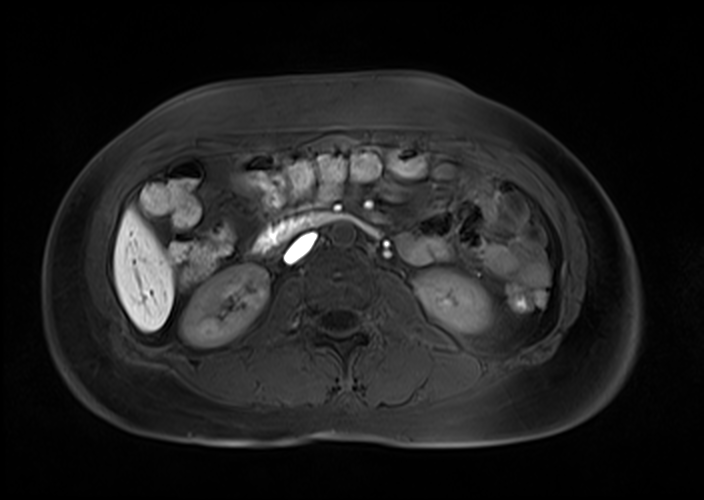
Preoperative liver MRI, hepatobiliary phase (gadoxetate), transverse slice.
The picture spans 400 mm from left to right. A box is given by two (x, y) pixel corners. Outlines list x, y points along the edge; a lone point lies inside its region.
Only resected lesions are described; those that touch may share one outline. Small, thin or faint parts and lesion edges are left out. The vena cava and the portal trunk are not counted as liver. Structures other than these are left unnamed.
Liver: (114, 208)-(171, 329). The right paraspinal musculature lies at (202, 348)-(339, 403). Left paraspinal musculature: (392, 373).
No lesion that was later resected is cut by this slice.